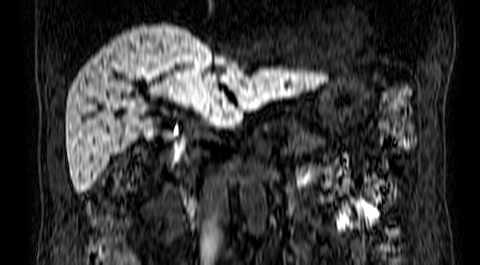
Hepatobiliary-phase MRI of the liver with Gd-EOB-DTPA, coronal reformat.
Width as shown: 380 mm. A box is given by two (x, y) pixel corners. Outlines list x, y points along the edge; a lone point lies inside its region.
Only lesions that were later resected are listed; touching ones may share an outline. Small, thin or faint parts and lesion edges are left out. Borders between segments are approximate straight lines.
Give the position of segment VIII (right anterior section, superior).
Outline (155, 23) (177, 25) (195, 35) (206, 48) (209, 77) (195, 95) (150, 95) (150, 80) (138, 81) (142, 95) (69, 95) (78, 73) (98, 50) (138, 25).
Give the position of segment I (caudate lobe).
Outline (206, 83) (218, 83) (225, 88) (231, 100) (243, 111) (239, 123) (231, 125) (230, 128) (218, 128) (193, 108) (192, 98).
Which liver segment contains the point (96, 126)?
Segment V (right anterior section, inferior).
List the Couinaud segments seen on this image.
Segments I, II, III, V and VIII.